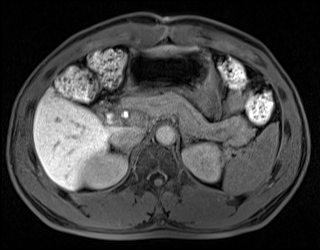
Liver MRI in the hepatobiliary phase after gadoxetic acid, transverse slice.
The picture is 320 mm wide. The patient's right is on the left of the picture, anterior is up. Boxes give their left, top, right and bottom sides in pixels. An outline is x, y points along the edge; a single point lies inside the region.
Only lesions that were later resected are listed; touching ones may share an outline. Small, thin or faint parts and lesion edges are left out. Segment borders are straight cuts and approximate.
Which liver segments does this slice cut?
Segments III, V and VI.
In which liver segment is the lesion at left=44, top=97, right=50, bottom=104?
Segment V.
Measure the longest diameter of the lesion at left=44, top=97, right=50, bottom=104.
About 8 mm.
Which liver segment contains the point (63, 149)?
Segment VI.
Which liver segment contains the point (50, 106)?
Segment V.